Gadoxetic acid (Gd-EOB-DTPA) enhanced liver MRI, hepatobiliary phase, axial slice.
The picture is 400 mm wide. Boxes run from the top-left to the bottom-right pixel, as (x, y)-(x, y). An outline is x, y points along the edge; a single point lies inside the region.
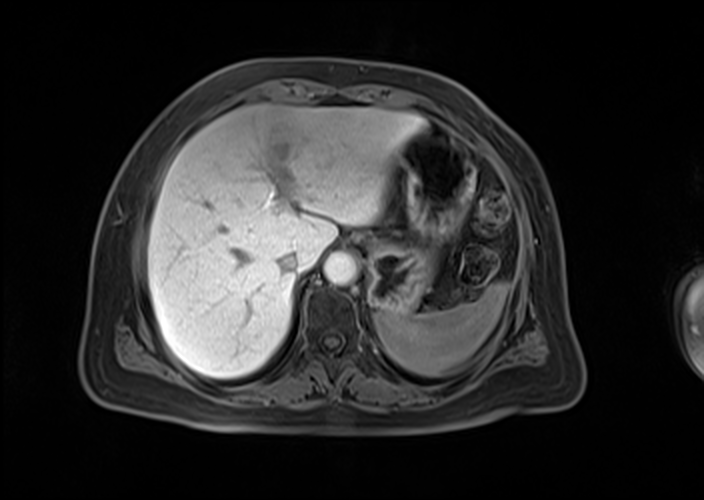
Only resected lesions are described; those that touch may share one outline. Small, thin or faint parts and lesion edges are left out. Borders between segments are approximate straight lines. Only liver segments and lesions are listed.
Couinaud segment I is seen at outline (288, 214) (317, 216) (337, 228) (335, 239) (307, 271) (298, 271) (296, 252) (286, 249) (282, 220). Couinaud segment II is seen at outline (284, 106) (407, 110) (425, 120) (427, 127) (412, 135) (391, 158) (383, 186) (383, 207) (373, 221) (365, 225) (346, 225) (300, 205) (300, 190) (288, 171) (286, 159). Couinaud segment IV: outline (254, 102) (283, 106) (287, 171) (275, 178) (273, 187) (275, 195) (291, 202) (297, 212) (283, 216) (283, 233) (189, 171) (174, 165) (178, 152) (190, 136) (226, 112). Couinaud segment VII occupies outline (162, 256) (277, 258) (277, 265) (295, 276) (295, 287) (291, 294) (291, 321) (273, 355) (261, 367) (237, 379) (214, 379) (184, 365) (164, 343) (148, 295) (148, 258). Couinaud segment VIII occupies outline (170, 164) (189, 172) (279, 230) (287, 251) (277, 257) (148, 257) (152, 212).